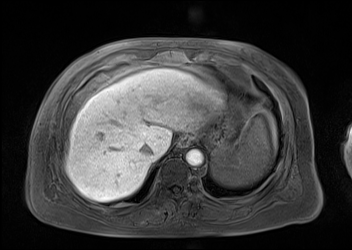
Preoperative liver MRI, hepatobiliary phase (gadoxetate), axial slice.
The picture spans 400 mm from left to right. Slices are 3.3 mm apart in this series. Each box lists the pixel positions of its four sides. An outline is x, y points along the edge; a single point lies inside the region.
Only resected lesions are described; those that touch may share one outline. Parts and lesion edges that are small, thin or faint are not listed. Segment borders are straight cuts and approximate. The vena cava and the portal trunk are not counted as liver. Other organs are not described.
Liver: outline (157, 68) (167, 68) (192, 75) (222, 95) (224, 106) (207, 111) (203, 124) (197, 129) (179, 131) (170, 128) (171, 138) (168, 148) (156, 161) (151, 162) (139, 186) (130, 194) (111, 200) (98, 200) (85, 196) (74, 186) (67, 171) (71, 130) (81, 108) (110, 85) (131, 75). The spleen lies at outline (256, 120) (263, 123) (265, 135) (267, 136) (268, 160) (264, 168) (259, 175) (237, 184) (218, 180) (213, 173) (214, 166) (234, 155) (246, 132).